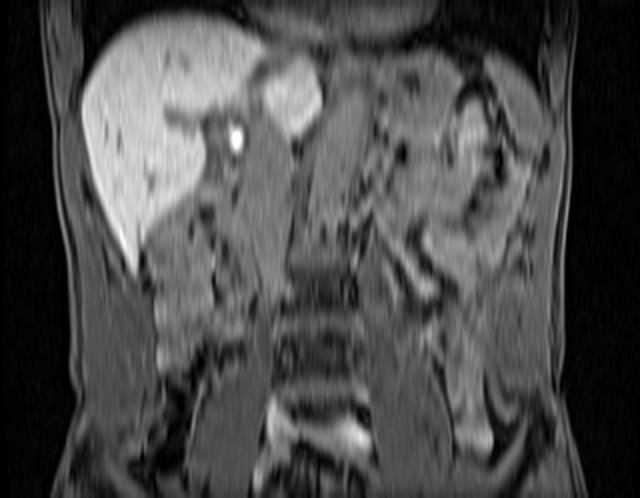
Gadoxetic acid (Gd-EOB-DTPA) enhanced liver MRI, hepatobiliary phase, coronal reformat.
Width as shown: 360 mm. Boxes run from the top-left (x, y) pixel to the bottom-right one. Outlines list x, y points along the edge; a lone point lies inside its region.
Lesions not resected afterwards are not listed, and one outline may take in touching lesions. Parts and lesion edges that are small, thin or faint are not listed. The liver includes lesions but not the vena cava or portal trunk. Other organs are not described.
The liver occupies outline 153,12 208,12 211,19 222,19 247,37 256,37 263,60 251,82 249,110 242,117 229,117 226,123 204,124 207,154 197,191 179,198 158,223 147,225 137,250 137,272 129,273 92,185 78,101 110,38 130,31 141,19 150,19 and outline 297,56 308,56 311,62 319,63 317,79 321,110 304,136 283,136 276,119 268,116 262,104 264,82 270,81 273,75 282,75. Spleen: outline 487,56 502,56 505,62 510,62 537,94 537,104 541,107 541,135 535,138 537,147 531,150 532,161 522,160 514,126 508,122 508,113 500,98 498,82 490,73.
This slice passes through no resected lesion.